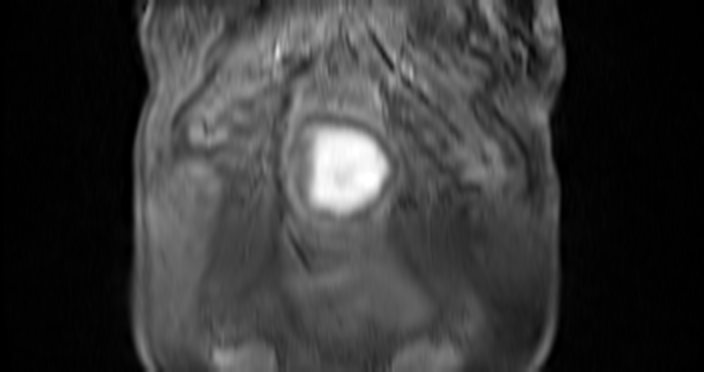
Gadoxetic acid (Gd-EOB-DTPA) enhanced liver MRI, hepatobiliary phase, coronal reconstruction from the axial series.
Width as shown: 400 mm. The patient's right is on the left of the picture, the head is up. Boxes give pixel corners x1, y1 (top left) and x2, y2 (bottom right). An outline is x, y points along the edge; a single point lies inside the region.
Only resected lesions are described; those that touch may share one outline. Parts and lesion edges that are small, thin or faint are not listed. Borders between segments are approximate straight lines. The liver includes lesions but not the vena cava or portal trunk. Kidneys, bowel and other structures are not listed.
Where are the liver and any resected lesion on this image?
The liver lies at x1=308 y1=122 x2=393 y2=214.